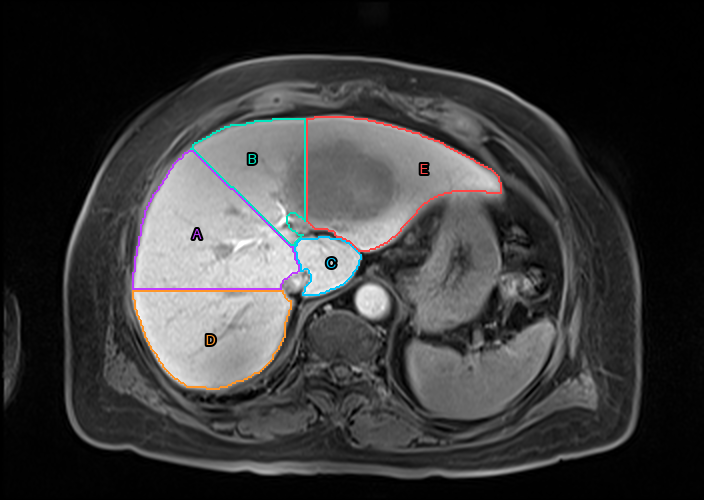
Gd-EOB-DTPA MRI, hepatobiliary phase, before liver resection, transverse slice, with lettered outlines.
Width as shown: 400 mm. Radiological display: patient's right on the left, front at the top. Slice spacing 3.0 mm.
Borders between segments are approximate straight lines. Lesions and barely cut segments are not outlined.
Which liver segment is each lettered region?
A: segment VIII
B: segment IV
C: segment I
D: segment VII
E: segment II